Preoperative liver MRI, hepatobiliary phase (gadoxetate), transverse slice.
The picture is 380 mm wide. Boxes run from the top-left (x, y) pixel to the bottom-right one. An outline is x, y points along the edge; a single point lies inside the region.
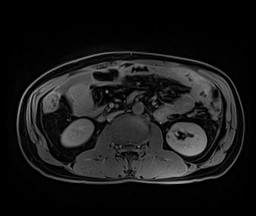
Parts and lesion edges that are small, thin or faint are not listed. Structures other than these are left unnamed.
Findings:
- Right back muscle group (paraspinal): outline 117,157 122,160 126,158 127,169 123,170 124,176 120,174 118,174 117,177 86,175 74,170 74,164 81,161 106,161 107,158 116,160
- Left back muscle group (paraspinal): outline 147,157 161,161 180,161 186,166 186,170 180,174 163,177 143,177 135,175 136,171 132,169 132,161 139,161 141,158 144,160